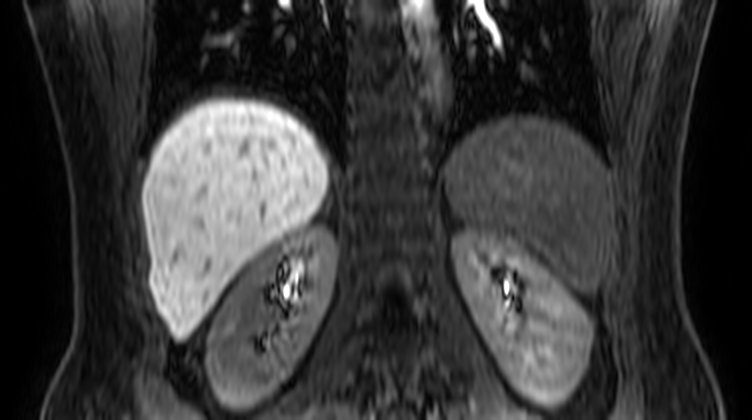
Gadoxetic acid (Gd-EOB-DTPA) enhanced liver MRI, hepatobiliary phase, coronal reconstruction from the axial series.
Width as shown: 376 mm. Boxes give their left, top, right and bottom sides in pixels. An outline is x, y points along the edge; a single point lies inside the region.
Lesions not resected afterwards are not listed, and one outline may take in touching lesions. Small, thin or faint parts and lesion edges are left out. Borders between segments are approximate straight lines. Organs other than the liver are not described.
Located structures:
- Segment VI: left=142, top=172, right=327, bottom=339
- Segment VII: left=150, top=100, right=325, bottom=171
No resected lesion lies on this slice.